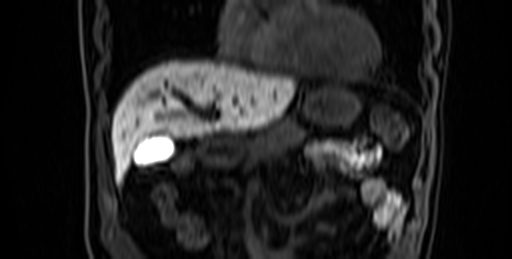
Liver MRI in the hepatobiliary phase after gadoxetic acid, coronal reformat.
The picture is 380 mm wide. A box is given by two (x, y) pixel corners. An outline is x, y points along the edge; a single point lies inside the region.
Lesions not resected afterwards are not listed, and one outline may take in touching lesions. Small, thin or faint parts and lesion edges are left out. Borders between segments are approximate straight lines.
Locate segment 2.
Outline (230, 65) (237, 65) (239, 69) (255, 69) (257, 73) (278, 73) (281, 77) (290, 77) (293, 82) (291, 99) (286, 105) (224, 104).
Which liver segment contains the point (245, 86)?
Segment 2.
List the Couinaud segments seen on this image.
Segments 2, 3, 4, 5 and 8.